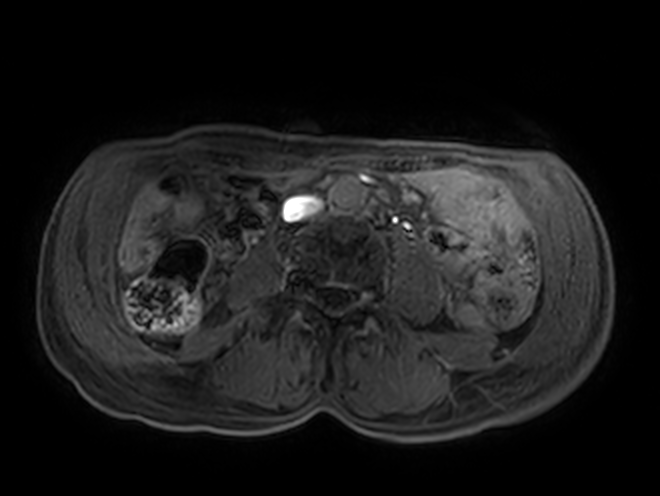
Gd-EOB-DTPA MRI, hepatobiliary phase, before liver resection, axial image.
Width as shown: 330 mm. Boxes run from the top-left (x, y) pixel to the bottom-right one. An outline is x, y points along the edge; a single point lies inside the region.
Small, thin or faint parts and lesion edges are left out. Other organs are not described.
On this slice:
- Right back muscle group (paraspinal): outline 284,338 295,338 309,354 295,388 307,396 303,403 295,409 288,409 283,403 268,409 218,391 214,368 228,350 244,342 277,342
- Left back muscle group (paraspinal): outline 372,340 385,344 384,356 393,356 400,342 417,348 420,360 425,356 441,368 447,380 445,391 415,413 400,409 368,415 358,409 352,396 360,384 350,367 350,348